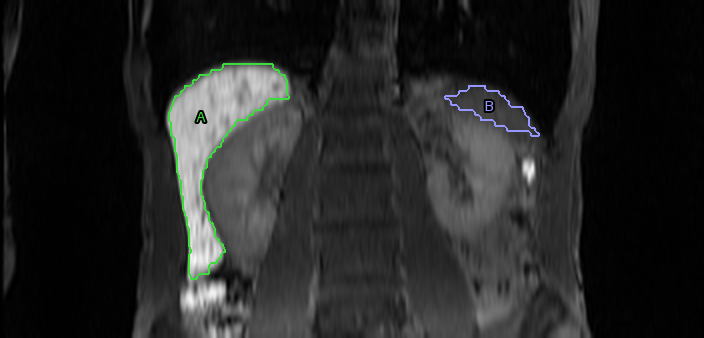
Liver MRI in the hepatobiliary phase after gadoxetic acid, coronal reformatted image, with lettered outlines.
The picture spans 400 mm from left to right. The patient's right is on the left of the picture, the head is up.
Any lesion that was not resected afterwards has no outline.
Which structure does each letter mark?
A: liver
B: spleen